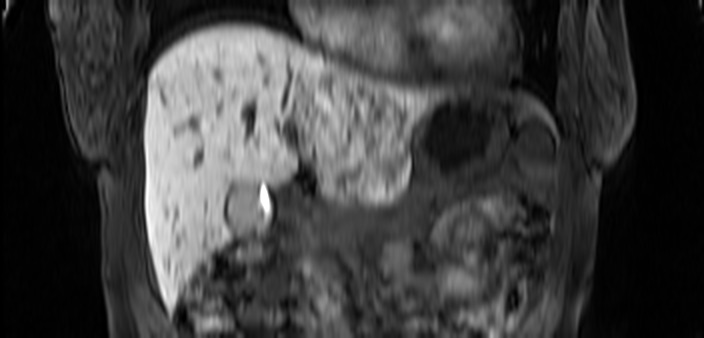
Hepatobiliary-phase MRI of the liver with Gd-EOB-DTPA, coronal reformatted image.
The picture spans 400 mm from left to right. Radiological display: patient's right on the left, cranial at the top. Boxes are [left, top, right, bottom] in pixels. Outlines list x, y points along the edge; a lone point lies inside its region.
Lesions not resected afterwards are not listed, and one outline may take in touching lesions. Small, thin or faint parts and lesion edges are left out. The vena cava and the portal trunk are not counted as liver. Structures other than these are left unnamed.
The liver is seen at outline 205,21 264,21 329,63 443,98 413,128 411,178 394,205 353,210 325,200 314,178 316,165 308,157 297,159 288,184 267,184 266,173 230,179 223,207 229,241 195,265 191,278 179,286 169,316 150,257 144,209 148,75 164,48. The spleen lies at [520, 127, 553, 173]. Focal liver lesion: [294, 79, 425, 210], 85 mm across on this slice.